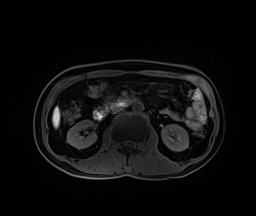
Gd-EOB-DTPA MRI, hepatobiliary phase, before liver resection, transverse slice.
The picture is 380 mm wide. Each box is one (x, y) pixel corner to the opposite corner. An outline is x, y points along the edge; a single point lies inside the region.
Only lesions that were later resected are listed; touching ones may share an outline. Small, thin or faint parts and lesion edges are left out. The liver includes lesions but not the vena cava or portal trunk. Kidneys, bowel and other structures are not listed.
The liver occupies (53, 107) to (59, 126). The right back muscle group (paraspinal) lies at (78, 149) to (122, 172). Left back muscle group (paraspinal): (132, 150) to (177, 173).
No resected lesion lies on this slice.